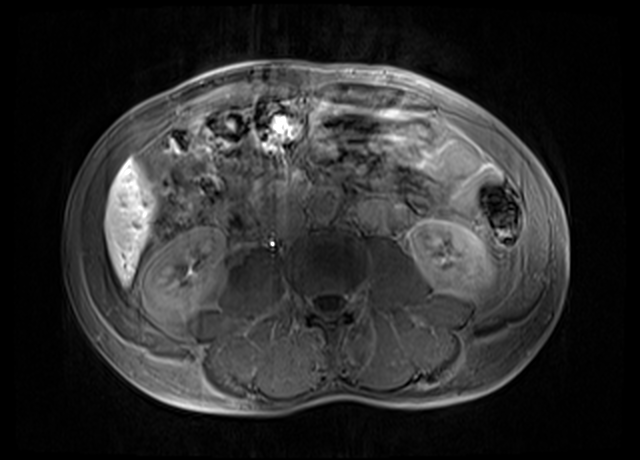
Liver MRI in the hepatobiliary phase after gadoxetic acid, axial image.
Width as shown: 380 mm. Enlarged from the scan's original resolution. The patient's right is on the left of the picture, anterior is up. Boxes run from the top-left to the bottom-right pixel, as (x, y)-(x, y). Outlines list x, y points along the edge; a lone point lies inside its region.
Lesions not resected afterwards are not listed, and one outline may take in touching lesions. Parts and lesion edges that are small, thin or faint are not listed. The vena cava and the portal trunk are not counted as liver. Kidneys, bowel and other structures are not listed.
{"liver": "outline (126, 162) (133, 164) (149, 194) (149, 213) (143, 247) (139, 250) (131, 279) (124, 283) (108, 249) (106, 210) (116, 176)", "right back muscle group (paraspinal)": "outline (250, 334) (259, 334) (262, 342) (293, 340) (294, 336) (309, 338) (317, 356) (313, 379) (301, 389) (264, 397) (257, 391) (214, 391) (196, 377) (194, 364) (200, 356) (224, 346) (243, 344) (244, 338)", "left back muscle group (paraspinal)": "outline (372, 326) (384, 330) (419, 326) (422, 330) (443, 334) (451, 342) (451, 359) (439, 373) (424, 375) (416, 371) (403, 385) (393, 389) (352, 385) (342, 363) (344, 336) (354, 328)"}